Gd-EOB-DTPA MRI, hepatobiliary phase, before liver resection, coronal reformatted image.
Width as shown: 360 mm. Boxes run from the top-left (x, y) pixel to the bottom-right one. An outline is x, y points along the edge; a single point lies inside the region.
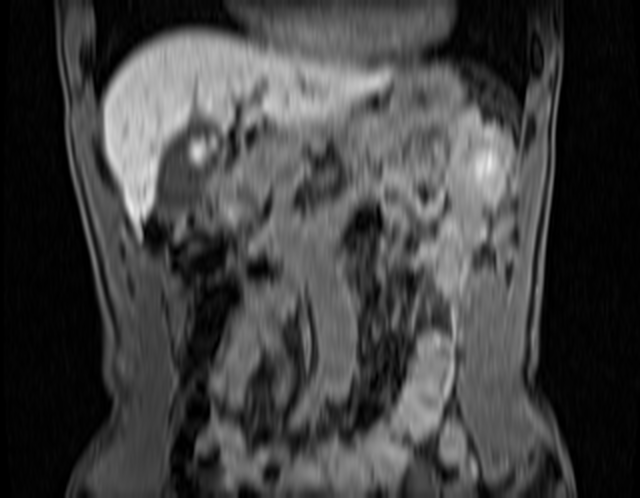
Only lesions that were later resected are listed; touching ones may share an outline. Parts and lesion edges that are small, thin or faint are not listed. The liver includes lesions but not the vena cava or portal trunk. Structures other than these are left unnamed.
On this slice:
- Liver: outline 161,31 226,31 250,37 255,50 271,56 342,56 390,68 391,79 376,99 361,99 344,117 308,130 189,123 161,150 155,197 137,242 106,160 98,101 120,63